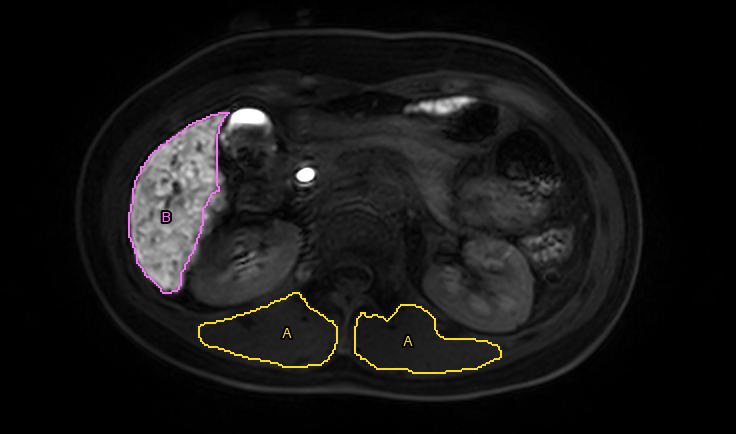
Preoperative liver MRI, hepatobiliary phase (gadoxetate), axial slice, with lettered outlines.
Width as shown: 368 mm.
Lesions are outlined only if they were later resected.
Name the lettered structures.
A: back muscle group (paraspinal)
B: liver